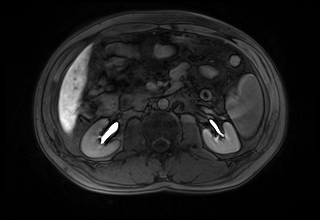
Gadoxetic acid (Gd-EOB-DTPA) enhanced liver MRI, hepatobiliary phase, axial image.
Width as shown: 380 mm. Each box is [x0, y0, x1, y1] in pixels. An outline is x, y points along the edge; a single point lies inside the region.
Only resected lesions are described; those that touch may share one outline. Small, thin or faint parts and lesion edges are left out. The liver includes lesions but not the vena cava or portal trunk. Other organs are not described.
Located structures:
- Liver: outline 86,48 87,48 87,61 85,66 85,80 76,102 73,126 69,131 66,131 61,123 59,115 60,93 67,72 77,57
- Spleen: outline 245,74 252,74 256,77 262,92 262,109 260,119 254,132 248,137 240,135 226,109 227,99 233,98 237,94 239,81
- Right paraspinal musculature: outline 141,156 145,158 147,161 154,159 160,161 160,173 153,179 152,182 137,184 108,182 107,180 99,177 96,172 96,166 98,164 116,163 117,161 131,160 140,158
- Left paraspinal musculature: outline 184,154 197,159 225,161 228,170 217,178 204,180 203,182 194,182 193,180 178,182 167,172 166,163 167,160 171,158 178,159
This slice passes through no resected lesion.